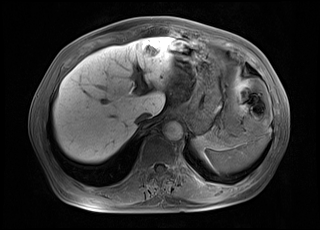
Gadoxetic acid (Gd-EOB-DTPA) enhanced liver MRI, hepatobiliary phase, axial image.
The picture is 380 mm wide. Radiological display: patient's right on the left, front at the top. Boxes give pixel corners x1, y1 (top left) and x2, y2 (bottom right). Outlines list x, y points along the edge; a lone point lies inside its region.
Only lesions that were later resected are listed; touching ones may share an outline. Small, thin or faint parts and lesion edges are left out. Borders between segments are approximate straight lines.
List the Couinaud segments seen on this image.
Couinaud segments I, III, IV, VII and VIII.
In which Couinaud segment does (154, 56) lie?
Couinaud segment III.
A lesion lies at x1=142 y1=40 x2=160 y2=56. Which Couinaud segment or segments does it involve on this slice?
Couinaud segment III.
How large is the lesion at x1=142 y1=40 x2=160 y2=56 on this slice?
About 24 mm.
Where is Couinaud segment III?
x1=135 y1=37 x2=184 y2=86.
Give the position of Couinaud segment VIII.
Outline 78,64 80,64 116,92 135,104 141,113 137,116 54,116 54,105 59,95 60,85 63,79.